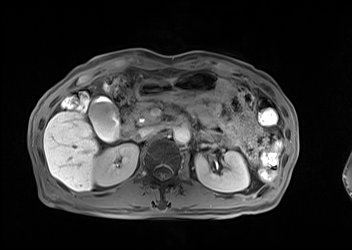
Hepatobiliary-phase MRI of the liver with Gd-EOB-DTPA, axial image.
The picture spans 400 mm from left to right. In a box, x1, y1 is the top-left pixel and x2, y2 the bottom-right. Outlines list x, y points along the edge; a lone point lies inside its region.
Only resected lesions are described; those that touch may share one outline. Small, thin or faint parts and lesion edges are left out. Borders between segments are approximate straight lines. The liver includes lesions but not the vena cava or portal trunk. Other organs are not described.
Liver: outline 62,112 78,113 84,122 89,125 91,129 91,138 98,146 98,151 92,160 93,188 88,191 77,191 67,186 52,175 49,169 44,151 45,130 52,118 57,113. Right paraspinal musculature: (134, 195). The left paraspinal musculature is seen at outline 184,185 190,185 207,192 208,194 215,198 230,201 231,202 229,204 213,208 171,207 171,204 166,199 167,194 173,190 177,190 179,194 182,195 184,193.
This slice passes through no resected lesion.